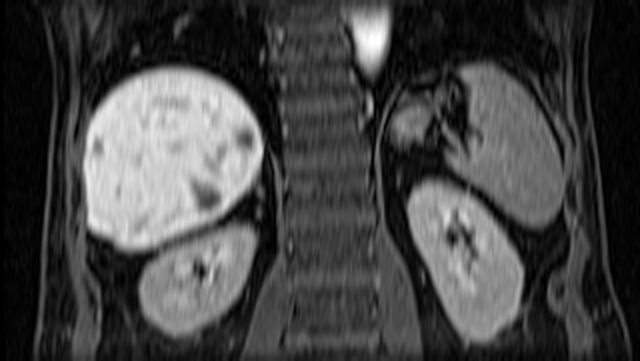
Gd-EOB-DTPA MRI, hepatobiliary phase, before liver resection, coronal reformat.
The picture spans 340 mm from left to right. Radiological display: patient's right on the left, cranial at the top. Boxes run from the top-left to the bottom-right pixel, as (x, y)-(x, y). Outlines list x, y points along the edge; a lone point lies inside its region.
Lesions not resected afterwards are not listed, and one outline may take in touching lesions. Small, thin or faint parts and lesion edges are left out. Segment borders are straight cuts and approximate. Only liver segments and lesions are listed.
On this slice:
- Segment 6: (84, 158)-(263, 253)
- Segment 7: (88, 68)-(261, 157)
- Focal liver lesion 1: (90, 135)-(105, 157); in segment 7; measuring 14 mm on this slice
- Focal liver lesion 2: (194, 192)-(221, 213) and (202, 152)-(221, 174); lying in segment 6; longest diameter 17 mm here (largest piece); darker than the surrounding parenchyma
- Focal liver lesion 3: (234, 124)-(253, 157); lying in segment 7; 19 mm across on this slice; hypointense to the surrounding liver